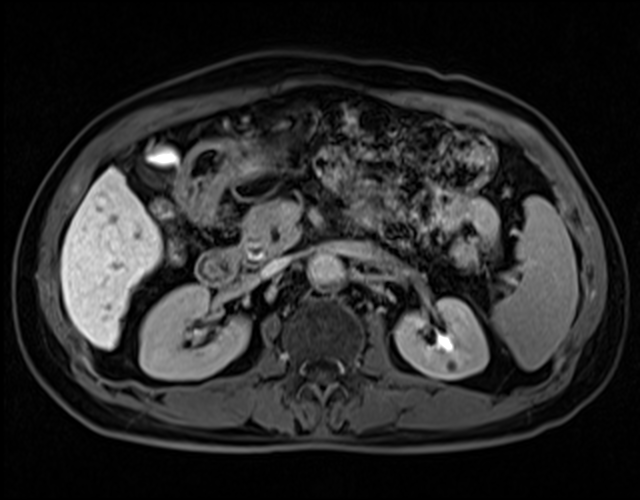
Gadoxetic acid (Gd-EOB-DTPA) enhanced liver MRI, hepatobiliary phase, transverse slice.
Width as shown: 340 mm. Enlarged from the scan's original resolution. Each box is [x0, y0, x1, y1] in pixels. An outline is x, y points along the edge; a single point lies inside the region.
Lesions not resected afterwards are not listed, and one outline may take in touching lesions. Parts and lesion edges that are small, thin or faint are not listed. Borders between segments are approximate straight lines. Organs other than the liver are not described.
{"segment V": "(111, 227)", "segment VI": "(96, 295)"}
This slice passes through no resected lesion.